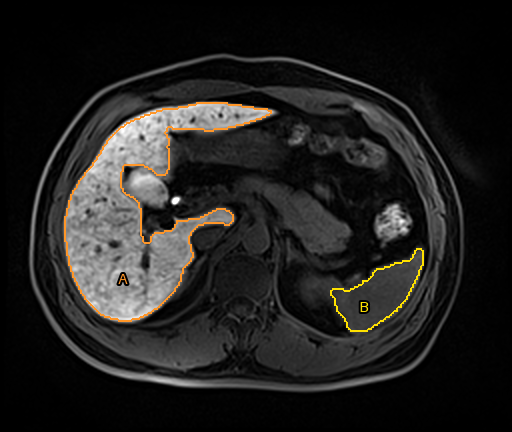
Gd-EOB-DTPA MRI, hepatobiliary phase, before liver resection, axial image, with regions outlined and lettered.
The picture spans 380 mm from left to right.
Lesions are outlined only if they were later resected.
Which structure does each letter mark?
A: liver
B: spleen